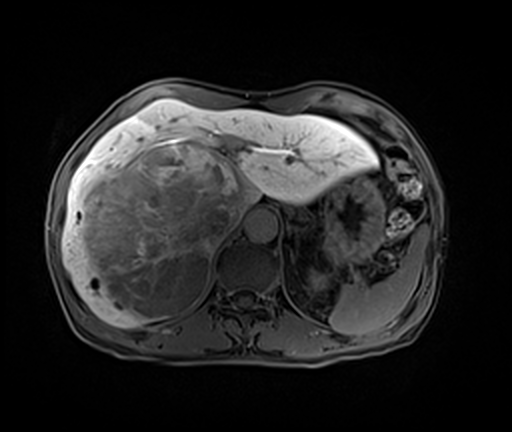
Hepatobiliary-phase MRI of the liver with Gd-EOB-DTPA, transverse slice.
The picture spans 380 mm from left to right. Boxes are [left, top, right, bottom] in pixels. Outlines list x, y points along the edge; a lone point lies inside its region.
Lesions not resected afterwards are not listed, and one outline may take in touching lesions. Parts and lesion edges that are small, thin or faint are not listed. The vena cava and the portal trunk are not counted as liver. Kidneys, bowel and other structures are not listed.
{"liver": "outline 166,98 183,100 200,108 251,108 282,114 315,114 349,126 377,154 379,165 373,173 338,179 309,201 278,201 262,193 231,226 225,241 215,250 209,279 199,299 165,319 124,327 98,315 66,271 60,245 60,232 66,219 66,194 76,170 98,138 122,120", "spleen": "outline 422,224 427,226 427,237 421,267 415,285 397,315 369,333 344,333 332,327 330,316 344,288 357,286 360,290 369,290 381,286 398,269 412,236", "liver lesion": "outline 164,142 205,144 233,162 241,176 241,207 211,250 209,279 197,299 161,317 142,317 118,309 106,295 104,270 92,251 92,216 104,180 129,168 148,148; measuring 138 mm on this slice; hypointense to the surrounding liver"}